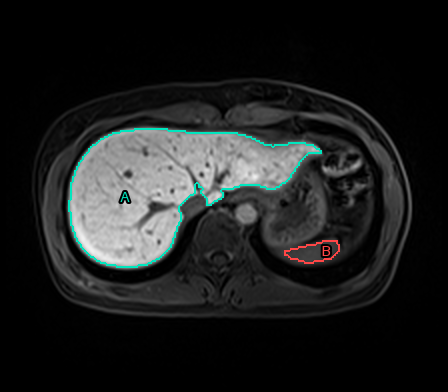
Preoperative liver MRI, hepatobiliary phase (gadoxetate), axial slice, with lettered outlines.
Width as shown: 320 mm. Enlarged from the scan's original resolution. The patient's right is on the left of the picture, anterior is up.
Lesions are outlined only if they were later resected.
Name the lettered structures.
A: liver
B: spleen